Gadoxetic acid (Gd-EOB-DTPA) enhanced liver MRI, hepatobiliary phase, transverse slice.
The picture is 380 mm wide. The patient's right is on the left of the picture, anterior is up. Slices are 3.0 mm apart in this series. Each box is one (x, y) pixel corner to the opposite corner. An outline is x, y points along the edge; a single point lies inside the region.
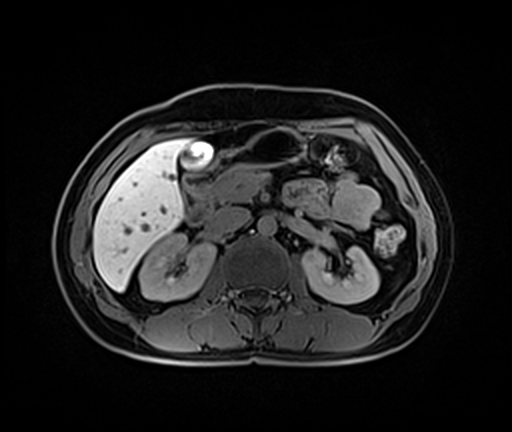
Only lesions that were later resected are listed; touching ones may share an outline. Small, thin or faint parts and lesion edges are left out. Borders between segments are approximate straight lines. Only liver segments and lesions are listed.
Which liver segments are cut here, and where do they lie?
Segment 5: outline 172,140 183,142 183,147 175,158 175,173 171,176 181,196 181,217 151,221 96,221 98,210 114,182 152,146. Segment 6 lies at outline 152,220 177,220 177,223 141,254 127,278 125,287 121,291 116,291 106,283 96,267 96,222.
No lesion that was later resected is cut by this slice.